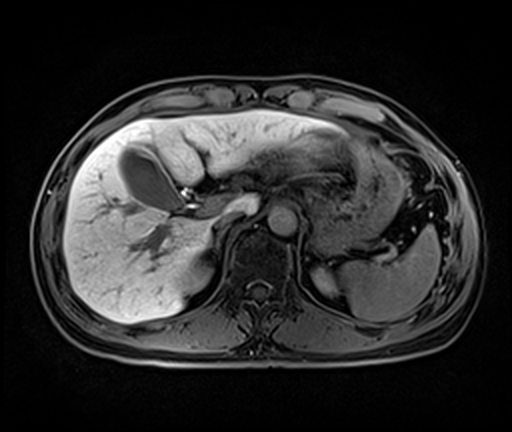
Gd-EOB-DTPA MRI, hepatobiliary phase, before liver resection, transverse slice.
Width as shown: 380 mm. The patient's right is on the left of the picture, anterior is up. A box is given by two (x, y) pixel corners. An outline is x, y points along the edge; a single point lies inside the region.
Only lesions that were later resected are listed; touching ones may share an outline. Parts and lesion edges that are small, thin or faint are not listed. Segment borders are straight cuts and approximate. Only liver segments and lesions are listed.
S1 lies at (226, 194)-(257, 215). S3 occupies (180, 110)-(327, 173). S4: outline (170, 118) (179, 118) (199, 156) (203, 173) (193, 183) (182, 183) (176, 179) (162, 159) (158, 148) (151, 143) (134, 143) (126, 147) (119, 157) (112, 155) (100, 145) (132, 122). S5: outline (98, 146) (117, 158) (119, 173) (136, 202) (157, 208) (168, 218) (211, 220) (209, 231) (162, 243) (170, 230) (167, 225) (158, 225) (143, 242) (145, 247) (68, 265) (64, 253) (64, 226) (70, 190) (80, 166). S6 is seen at outline (202, 232) (209, 232) (209, 239) (205, 247) (193, 258) (181, 282) (181, 309) (171, 315) (142, 319) (133, 323) (114, 321) (92, 309) (72, 287) (68, 266) (140, 248) (157, 250) (164, 242).
No lesion that was later resected is cut by this slice.